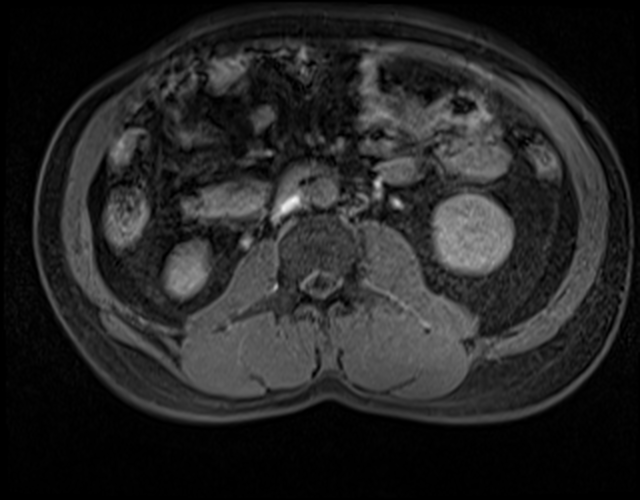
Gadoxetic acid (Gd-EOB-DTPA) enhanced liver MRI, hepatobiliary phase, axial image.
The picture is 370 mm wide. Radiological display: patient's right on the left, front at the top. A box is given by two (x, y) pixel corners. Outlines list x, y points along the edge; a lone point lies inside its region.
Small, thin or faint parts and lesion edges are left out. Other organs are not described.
On this slice:
- Right back muscle group (paraspinal): (182, 312)-(315, 397)
- Left back muscle group (paraspinal): (336, 308)-(469, 397)